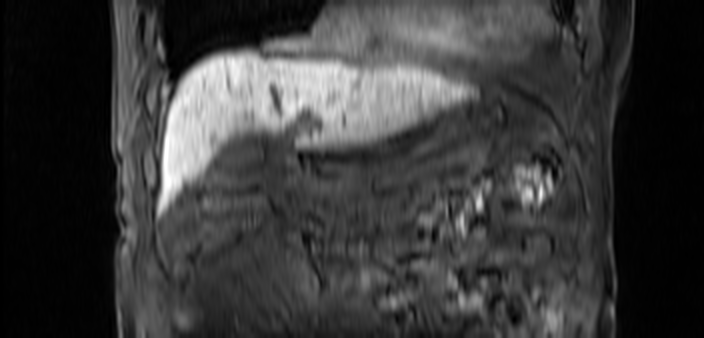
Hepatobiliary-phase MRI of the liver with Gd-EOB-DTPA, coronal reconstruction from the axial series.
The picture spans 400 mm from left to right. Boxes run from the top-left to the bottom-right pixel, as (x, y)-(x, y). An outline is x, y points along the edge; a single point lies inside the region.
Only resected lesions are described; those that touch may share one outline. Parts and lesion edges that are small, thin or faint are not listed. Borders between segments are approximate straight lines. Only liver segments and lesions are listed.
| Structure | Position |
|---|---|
| segment II | (391, 89) |
| segment III | (332, 131) |
| segment IV | (272, 92) |
| segment V | (186, 154) |
| segment VIII | (206, 102) |
No resected lesion lies on this slice.